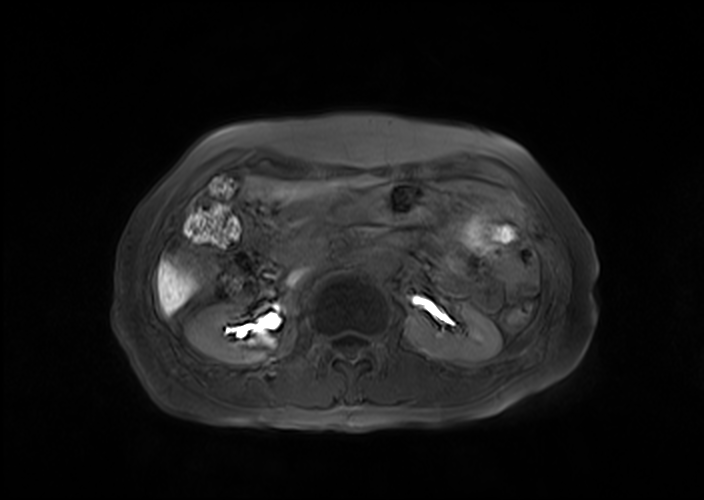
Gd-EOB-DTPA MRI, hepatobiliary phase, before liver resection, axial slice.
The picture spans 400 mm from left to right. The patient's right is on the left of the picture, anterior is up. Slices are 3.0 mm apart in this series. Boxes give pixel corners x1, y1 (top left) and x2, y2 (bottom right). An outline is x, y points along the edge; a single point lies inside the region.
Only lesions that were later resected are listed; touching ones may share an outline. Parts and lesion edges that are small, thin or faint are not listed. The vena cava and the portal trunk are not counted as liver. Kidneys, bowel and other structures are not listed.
{"liver": "x1=160 y1=266 x2=189 y2=309", "right paraspinal musculature": "(297, 383)", "left paraspinal musculature": "(407, 379)"}
This slice passes through no resected lesion.